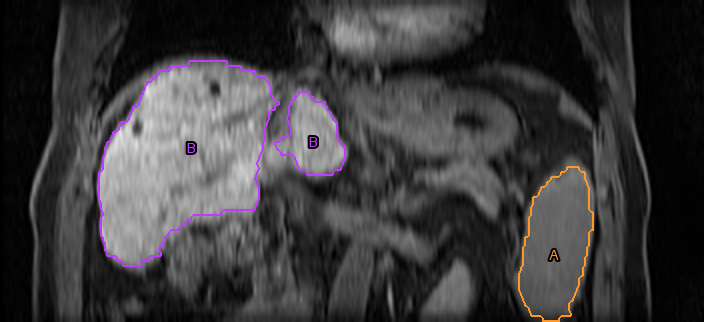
Gd-EOB-DTPA MRI, hepatobiliary phase, before liver resection, coronal reconstruction from the axial series, with regions outlined and lettered.
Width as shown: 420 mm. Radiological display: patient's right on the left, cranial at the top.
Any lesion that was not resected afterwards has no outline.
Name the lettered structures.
A: spleen
B: liver